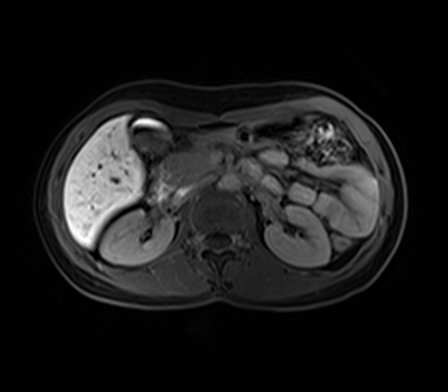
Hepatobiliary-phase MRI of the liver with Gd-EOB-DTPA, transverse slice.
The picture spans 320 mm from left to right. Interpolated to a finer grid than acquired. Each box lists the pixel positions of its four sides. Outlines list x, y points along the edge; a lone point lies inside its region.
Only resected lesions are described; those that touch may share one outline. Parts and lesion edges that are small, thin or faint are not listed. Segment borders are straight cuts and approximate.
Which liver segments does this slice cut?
Segments 5 and 6.
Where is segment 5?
Outline (122, 116) (125, 118) (129, 149) (141, 166) (139, 189) (111, 179) (70, 171) (86, 142) (106, 122).
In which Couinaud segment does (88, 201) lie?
Segment 6.
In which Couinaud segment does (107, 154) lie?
Segment 5.